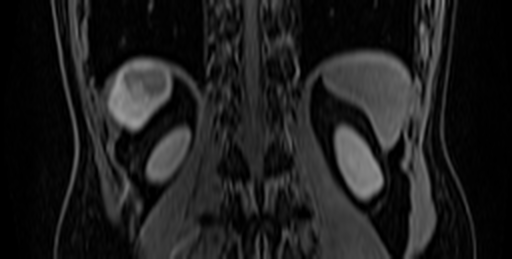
Gadoxetic acid (Gd-EOB-DTPA) enhanced liver MRI, hepatobiliary phase, coronal reconstruction from the axial series.
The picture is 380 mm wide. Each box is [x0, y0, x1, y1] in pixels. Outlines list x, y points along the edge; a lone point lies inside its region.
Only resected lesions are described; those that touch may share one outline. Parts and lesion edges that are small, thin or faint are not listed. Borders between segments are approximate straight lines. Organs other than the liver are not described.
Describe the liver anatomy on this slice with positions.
Segment 6 lies at (133, 117). Segment 7 lies at (142, 85). The liver lesion is seen at [122, 65, 171, 96], in segment 7, 36 mm across on this slice, hypointense relative to the liver.